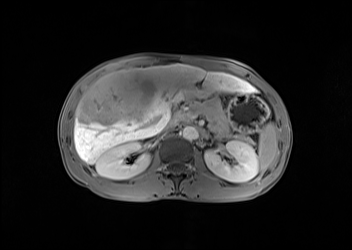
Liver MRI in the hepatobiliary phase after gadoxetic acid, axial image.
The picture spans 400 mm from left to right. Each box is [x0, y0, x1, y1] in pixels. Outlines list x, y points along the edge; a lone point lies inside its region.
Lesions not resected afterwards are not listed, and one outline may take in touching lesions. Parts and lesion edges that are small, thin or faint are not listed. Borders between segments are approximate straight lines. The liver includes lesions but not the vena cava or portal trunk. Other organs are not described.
The liver lies at outline 174,63 190,64 207,72 233,74 252,84 260,92 204,92 201,91 202,79 195,81 190,90 182,89 172,93 162,90 162,101 169,103 169,119 164,128 150,137 115,145 102,153 92,164 84,161 75,147 74,124 75,112 85,91 104,75 119,69 149,68. The spleen occupies [260, 126, 276, 162]. The right paraspinal muscle group lies at (153, 186). Left paraspinal muscle group: [180, 175, 246, 197]. The focal liver lesion lies at [77, 68, 157, 124], lying in segments IV, V and VI, 99 mm across on this slice, hypointense relative to the liver.